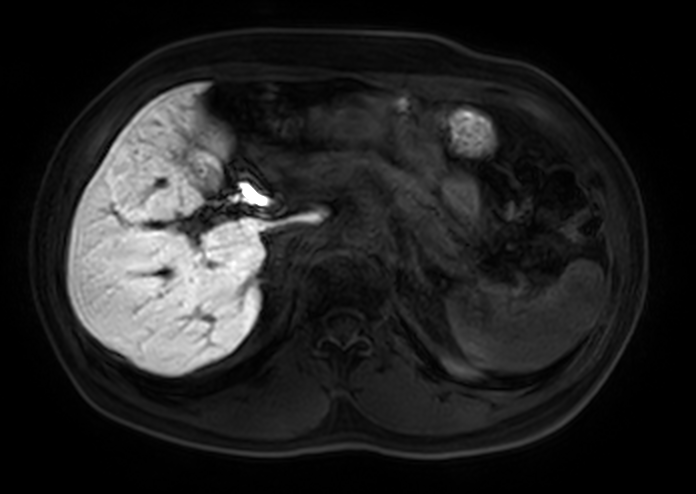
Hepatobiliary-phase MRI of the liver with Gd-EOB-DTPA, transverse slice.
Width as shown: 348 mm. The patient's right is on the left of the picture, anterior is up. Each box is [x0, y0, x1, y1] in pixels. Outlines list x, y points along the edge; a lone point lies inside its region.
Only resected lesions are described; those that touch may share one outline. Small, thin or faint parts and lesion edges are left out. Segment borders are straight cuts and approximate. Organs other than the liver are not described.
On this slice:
- Segment I (caudate lobe): outline 300,212 319,212 320,214 325,214 327,217 317,225 274,223 273,225 267,226 267,233 264,233 260,229 260,222 264,220 269,220 270,218 283,218 284,216 295,216
- Segment IV (left medial section): outline 194,84 205,84 197,96 199,109 208,118 213,118 218,126 227,130 237,140 235,147 225,159 222,159 162,97 164,94
- Segment V (right anterior section, inferior): outline 160,98 219,157 207,151 172,157 207,207 167,223 140,221 141,231 177,232 195,248 214,226 253,218 263,241 70,295 72,220 80,194 128,126
- Segment VI (right posterior section, inferior): outline 260,242 265,261 257,277 263,303 255,323 233,353 187,375 140,369 119,351 104,347 78,319 68,295 179,268
- Hepatic lesion: [104, 142, 135, 187]; in segment V; longest diameter 24 mm here